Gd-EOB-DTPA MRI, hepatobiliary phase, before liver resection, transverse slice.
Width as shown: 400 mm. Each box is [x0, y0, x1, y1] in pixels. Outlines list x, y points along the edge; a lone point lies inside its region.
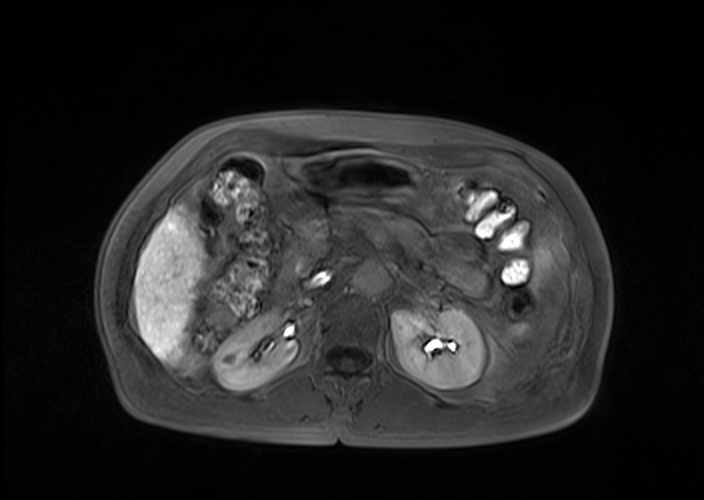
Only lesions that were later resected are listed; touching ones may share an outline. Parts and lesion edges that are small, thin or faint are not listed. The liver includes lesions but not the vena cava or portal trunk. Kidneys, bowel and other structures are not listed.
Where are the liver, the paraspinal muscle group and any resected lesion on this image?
Liver: outline 170,210 183,210 197,228 203,240 203,263 195,299 189,304 181,351 173,359 164,359 140,333 136,315 136,276 150,236. The right paraspinal muscle group lies at (295, 398). The left paraspinal muscle group is seen at (394, 408).